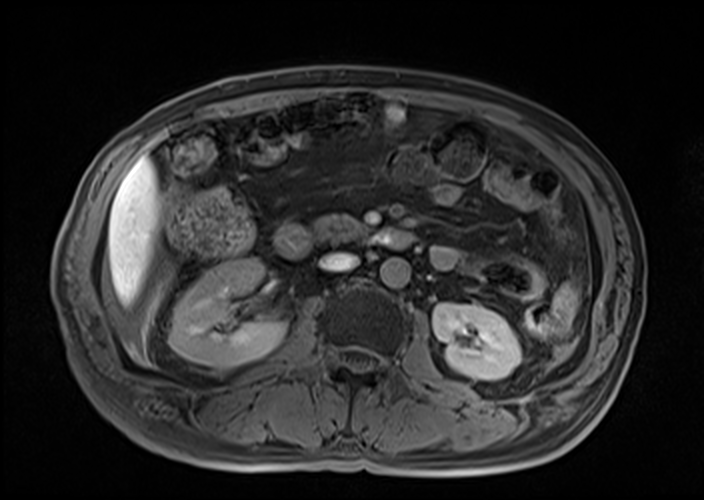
Preoperative liver MRI, hepatobiliary phase (gadoxetate), axial image.
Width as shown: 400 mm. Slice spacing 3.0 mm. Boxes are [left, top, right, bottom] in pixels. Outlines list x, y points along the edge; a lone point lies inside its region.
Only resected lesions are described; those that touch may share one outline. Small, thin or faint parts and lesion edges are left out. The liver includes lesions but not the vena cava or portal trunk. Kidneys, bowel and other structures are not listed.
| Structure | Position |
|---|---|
| liver | outline 140,160 145,160 153,172 155,221 137,289 129,301 124,301 112,275 110,214 124,178 |
| right paraspinal muscle group (erector spinae) | outline 276,384 303,384 310,390 331,390 341,400 343,408 339,427 320,437 315,445 304,447 271,433 266,433 261,441 226,441 200,425 200,412 208,402 |
| left paraspinal muscle group (erector spinae) | outline 362,394 388,404 407,398 416,404 451,406 458,412 470,404 493,404 511,414 513,425 493,443 473,451 456,451 449,439 436,439 423,447 382,453 366,445 354,429 354,408 |
No resected lesion lies on this slice.